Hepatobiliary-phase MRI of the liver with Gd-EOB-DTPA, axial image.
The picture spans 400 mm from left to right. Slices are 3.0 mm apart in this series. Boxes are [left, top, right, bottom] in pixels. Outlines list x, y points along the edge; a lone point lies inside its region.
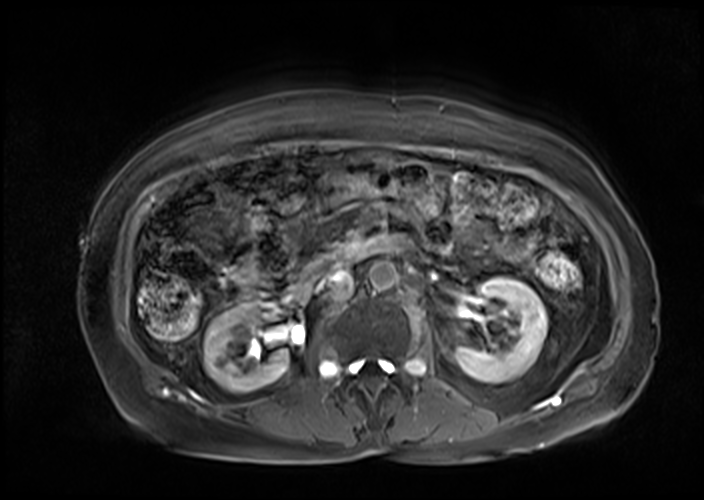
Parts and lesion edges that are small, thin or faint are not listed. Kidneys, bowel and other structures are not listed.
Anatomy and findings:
- Right back muscle group (paraspinal): outline 306,390 323,392 340,408 346,398 351,396 355,400 363,410 363,423 355,430 353,443 317,437 286,437 268,431 250,419 250,406 254,402 262,398 279,400 286,394
- Left back muscle group (paraspinal): outline 424,390 463,400 472,408 487,408 495,414 495,425 481,435 465,439 392,439 388,430 396,420 393,417 386,419 384,406 396,396 411,402